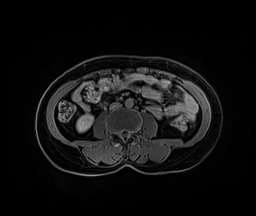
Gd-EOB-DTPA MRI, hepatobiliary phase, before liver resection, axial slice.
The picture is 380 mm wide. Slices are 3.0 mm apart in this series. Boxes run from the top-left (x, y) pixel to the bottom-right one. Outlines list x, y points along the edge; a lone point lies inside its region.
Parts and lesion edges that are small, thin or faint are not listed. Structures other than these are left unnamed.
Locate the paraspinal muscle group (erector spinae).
The right paraspinal muscle group (erector spinae) lies at outline 107,139 109,139 111,142 111,148 112,148 115,144 118,144 121,146 122,156 115,162 106,163 102,160 95,161 84,154 84,150 88,148 96,148 100,143 104,142. The left paraspinal muscle group (erector spinae) occupies outline 144,140 169,147 169,154 164,155 156,162 150,158 147,158 144,162 137,162 142,155 140,153 132,160 132,146 139,145 142,148 141,141 143,142.